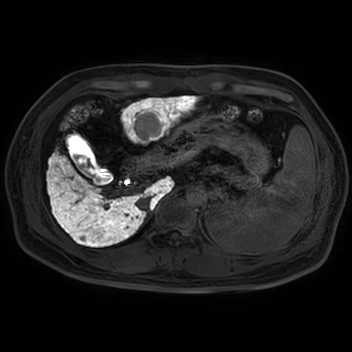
Gadoxetic acid (Gd-EOB-DTPA) enhanced liver MRI, hepatobiliary phase, axial slice.
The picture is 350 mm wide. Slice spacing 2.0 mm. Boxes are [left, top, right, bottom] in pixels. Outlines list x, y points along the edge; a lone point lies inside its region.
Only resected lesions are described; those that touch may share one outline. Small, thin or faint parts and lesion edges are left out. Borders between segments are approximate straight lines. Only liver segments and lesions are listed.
Segment 1 occupies outline 166,177 169,177 172,181 173,183 172,187 166,194 157,201 157,205 153,211 150,208 150,201 152,198 149,195 146,195 144,192 147,188 151,186 154,183. Segment 3 lies at outline 180,96 192,96 195,100 189,109 180,113 161,135 147,141 135,141 129,136 122,120 123,111 127,107 148,98. Segment 5: outline 53,154 57,154 66,159 74,171 96,190 104,201 116,198 122,199 130,196 138,197 59,222 52,210 46,179 48,161. Segment 6 occupies outline 135,198 140,198 136,199 132,203 140,211 146,213 141,225 127,240 119,244 95,246 79,243 60,224 62,221. Lesion: outline 145,113 154,114 159,119 162,127 157,136 150,136 148,140 141,139 137,135 134,128 136,119, in segment 3, longest diameter 29 mm here, hypointense to the surrounding liver.